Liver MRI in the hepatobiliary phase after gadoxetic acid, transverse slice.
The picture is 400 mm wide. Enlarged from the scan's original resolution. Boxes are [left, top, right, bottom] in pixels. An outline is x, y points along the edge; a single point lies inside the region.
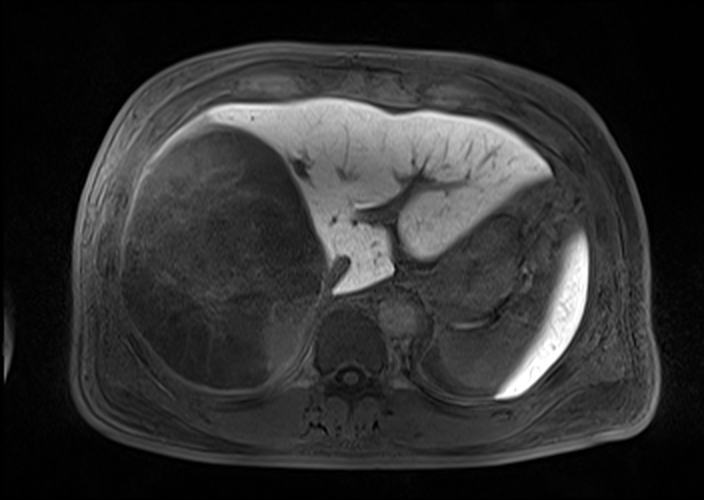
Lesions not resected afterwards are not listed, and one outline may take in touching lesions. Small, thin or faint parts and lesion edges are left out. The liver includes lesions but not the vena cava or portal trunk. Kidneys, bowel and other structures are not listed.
The liver lies at box [120, 98, 551, 395] and outline 578,230 583,230 589,240 589,289 581,323 559,359 533,385 517,397 496,399 492,396 540,333 560,269 562,250. Spleen: [436, 318, 531, 391]. Liver lesion: [120, 124, 329, 395], measuring 155 mm on this slice, hypointense relative to the liver.